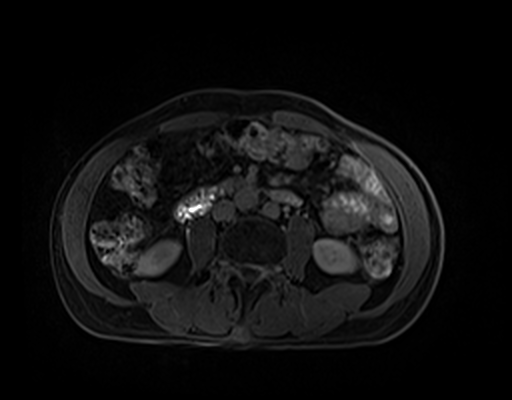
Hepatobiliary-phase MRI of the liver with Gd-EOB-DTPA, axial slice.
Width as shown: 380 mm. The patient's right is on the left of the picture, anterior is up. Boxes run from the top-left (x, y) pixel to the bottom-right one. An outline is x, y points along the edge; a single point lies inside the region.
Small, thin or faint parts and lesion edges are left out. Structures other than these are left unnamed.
Right paraspinal musculature: outline 216,288 229,288 235,307 239,308 239,319 225,333 210,333 199,327 193,333 172,333 150,315 154,306 170,298 199,298 206,290 209,290 209,301 213,302. The left paraspinal musculature occupies outline 290,288 303,288 314,298 341,302 347,308 343,321 323,335 292,335 291,329 285,335 254,333 248,323 248,312 256,305 256,300 262,294 275,292 281,306.